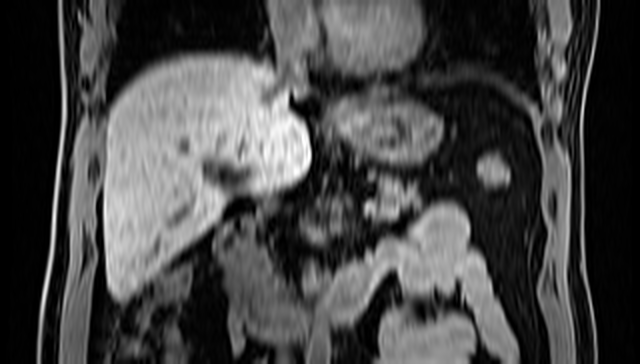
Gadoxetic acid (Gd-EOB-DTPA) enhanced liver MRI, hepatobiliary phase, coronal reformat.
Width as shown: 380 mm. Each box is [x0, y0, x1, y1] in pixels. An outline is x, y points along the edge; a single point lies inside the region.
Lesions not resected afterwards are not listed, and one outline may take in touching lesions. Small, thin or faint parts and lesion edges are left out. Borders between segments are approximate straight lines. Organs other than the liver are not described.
{"Couinaud segment I": "outline 281,101 287,101 289,109 300,116 307,127 311,160 305,175 298,181 291,181 288,186 275,186 272,191 259,191 252,180 250,158 260,140 260,132", "Couinaud segment IV": "outline 272,91 284,91 287,97 287,100 281,100 279,102 279,104 275,107 273,114 269,117 268,120 266,120 266,112 270,109 270,107 266,104 266,102 270,99", "Couinaud segment V": "outline 107,161 202,161 203,175 210,177 215,187 227,193 217,221 175,252 168,262 163,262 144,282 139,282 127,294 126,302 119,302 110,291 106,276 104,183", "Couinaud segment VIII": "outline 190,51 225,51 265,67 271,82 265,102 269,109 249,161 227,161 224,156 109,161 106,137 114,102 149,66"}
No resected lesion lies on this slice.